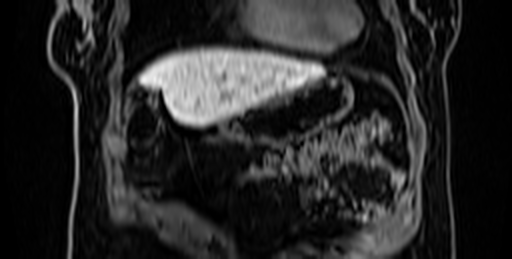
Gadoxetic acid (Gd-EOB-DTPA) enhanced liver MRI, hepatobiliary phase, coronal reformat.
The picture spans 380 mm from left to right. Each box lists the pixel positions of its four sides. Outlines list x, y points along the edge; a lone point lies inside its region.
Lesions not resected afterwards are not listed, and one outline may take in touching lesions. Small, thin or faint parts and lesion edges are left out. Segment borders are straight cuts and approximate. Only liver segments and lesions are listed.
Segment 2 lies at outline (196, 49) (251, 49) (253, 53) (279, 53) (281, 57) (297, 57) (299, 61) (317, 61) (323, 69) (323, 75) (317, 76) (314, 80) (178, 80) (190, 71). Segment 3 occupies outline (171, 81) (305, 83) (298, 88) (279, 92) (276, 96) (269, 96) (261, 104) (253, 104) (243, 112) (233, 112) (231, 116) (211, 120) (209, 124) (184, 124) (182, 120) (176, 120) (164, 99) (164, 86). Segment 4 lies at outline (192, 49) (195, 49) (195, 55) (191, 67) (177, 80) (171, 80) (163, 88) (149, 88) (142, 83) (140, 78) (148, 65) (160, 61) (162, 57) (170, 57) (172, 53) (190, 53).
This slice passes through no resected lesion.